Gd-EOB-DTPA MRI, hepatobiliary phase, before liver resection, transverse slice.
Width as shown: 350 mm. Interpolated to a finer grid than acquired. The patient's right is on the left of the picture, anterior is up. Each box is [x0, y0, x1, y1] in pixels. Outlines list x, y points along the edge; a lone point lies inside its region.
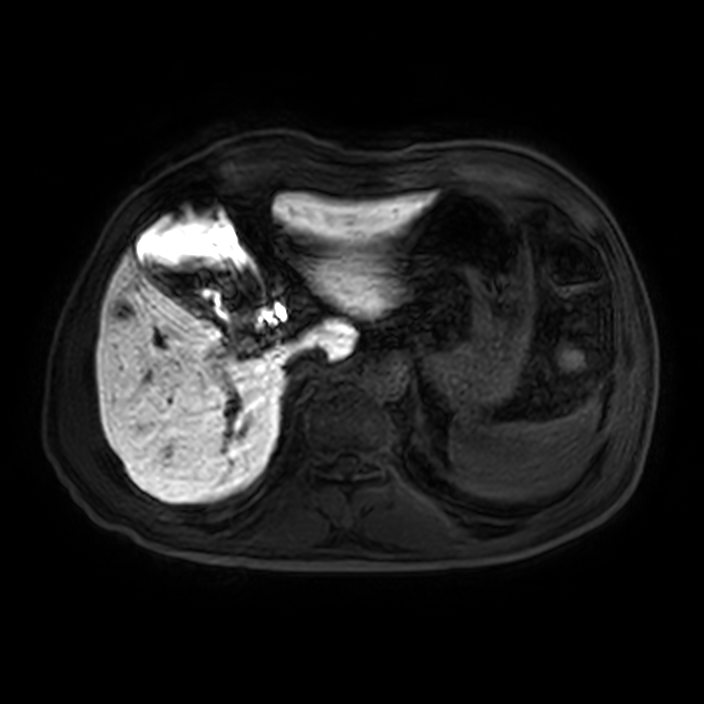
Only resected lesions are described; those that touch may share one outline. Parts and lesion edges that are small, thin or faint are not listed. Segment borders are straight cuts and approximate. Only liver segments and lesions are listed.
Segment 1 occupies outline 330,320 341,320 349,324 357,334 353,349 345,357 330,359 319,347 306,347 305,349 294,347 310,330 319,328. Segment 3 is seen at outline 286,192 303,192 340,204 429,196 429,201 395,233 373,244 381,275 393,288 385,309 377,315 352,313 316,287 312,272 328,257 332,246 313,233 290,227 274,213 276,198. Segment 5 is seen at outline 132,248 141,281 156,294 216,336 242,348 287,350 283,361 265,369 226,371 203,385 168,385 100,399 96,371 100,312 116,272. Segment 6: outline 276,366 281,368 283,383 277,400 273,447 263,469 229,493 203,501 160,499 130,477 106,437 100,400 168,386 203,386 230,374. Hepatic lesion: outline 118,298 121,298 122,300 129,302 133,306 135,313 133,314 133,317 131,319 128,319 127,321 116,321 115,319 112,319 112,316 110,315 110,308 112,307 114,300 117,300, located in segment 5, 13 mm across on this slice, darker than the surrounding parenchyma.